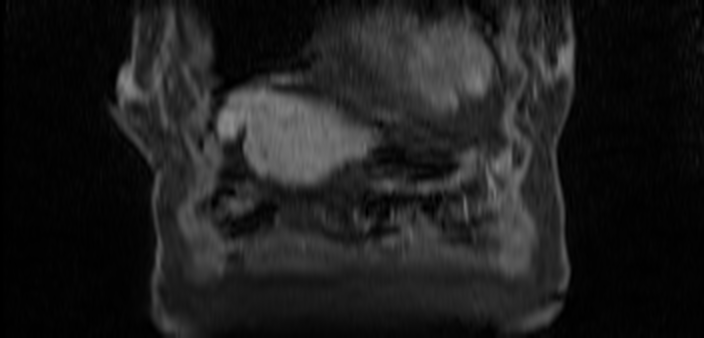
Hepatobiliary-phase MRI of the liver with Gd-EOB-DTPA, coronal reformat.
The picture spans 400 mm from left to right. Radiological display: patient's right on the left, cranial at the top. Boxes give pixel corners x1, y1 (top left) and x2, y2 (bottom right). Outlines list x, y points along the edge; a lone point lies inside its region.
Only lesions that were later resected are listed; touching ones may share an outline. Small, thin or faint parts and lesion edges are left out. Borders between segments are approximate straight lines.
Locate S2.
Outline 291,100 314,100 317,106 332,106 333,110 286,110.
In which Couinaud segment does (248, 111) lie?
S4.
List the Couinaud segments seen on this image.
S2, S3 and S4.
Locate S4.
Outline 235,95 270,95 273,100 288,100 289,104 252,131 239,126 237,135 229,136 223,142 216,135 214,122.
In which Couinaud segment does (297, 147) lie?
S3.